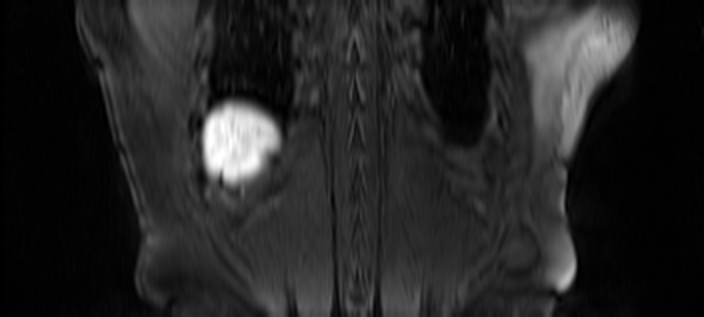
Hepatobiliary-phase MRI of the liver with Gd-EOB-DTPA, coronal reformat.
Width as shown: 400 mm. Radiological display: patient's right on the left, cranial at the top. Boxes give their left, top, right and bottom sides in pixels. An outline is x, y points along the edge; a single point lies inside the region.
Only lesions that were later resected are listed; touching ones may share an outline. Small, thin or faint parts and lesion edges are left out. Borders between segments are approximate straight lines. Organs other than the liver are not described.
Couinaud segment VI is seen at left=202, top=126, right=279, bottom=184. Couinaud segment VII lies at left=208, top=111, right=269, bottom=126.
No lesion that was later resected is cut by this slice.